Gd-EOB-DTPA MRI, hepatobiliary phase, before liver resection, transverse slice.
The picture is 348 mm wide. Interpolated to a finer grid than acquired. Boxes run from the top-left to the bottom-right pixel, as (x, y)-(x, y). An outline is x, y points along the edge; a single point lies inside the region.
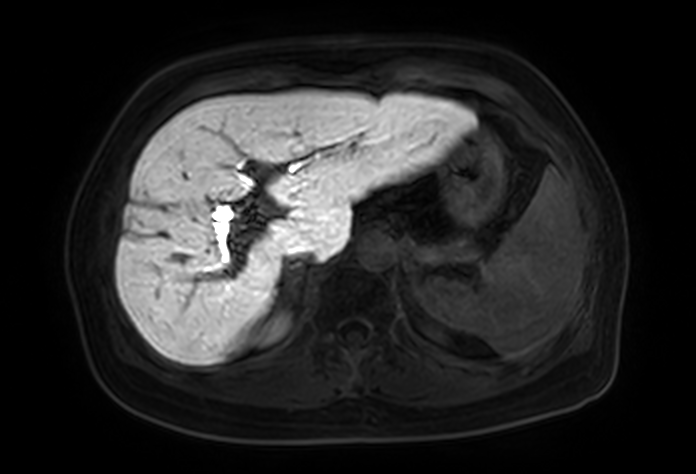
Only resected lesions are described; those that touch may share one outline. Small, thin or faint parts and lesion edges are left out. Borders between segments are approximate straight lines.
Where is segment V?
Outline (142, 150) (215, 198) (209, 201) (223, 259) (118, 257) (122, 208) (134, 201) (130, 197) (130, 180) and outline (272, 234) (283, 254) (281, 259) (258, 259) (257, 257) (250, 257) (250, 250) (258, 242) (261, 242) (264, 238).
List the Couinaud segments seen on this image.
Segments I, III, IV, V and VI.
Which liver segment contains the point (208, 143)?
Segment IV.
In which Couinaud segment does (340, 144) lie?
Segment III.
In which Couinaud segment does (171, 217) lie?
Segment V.